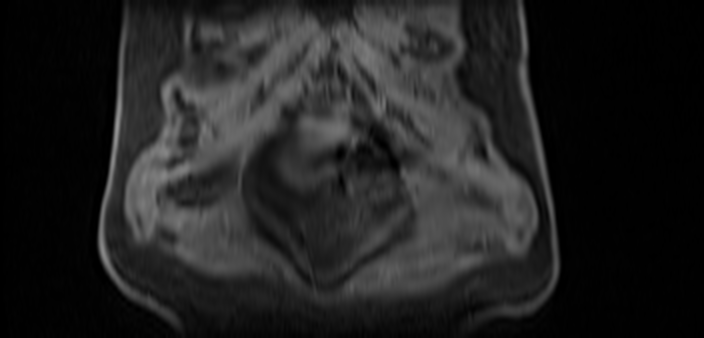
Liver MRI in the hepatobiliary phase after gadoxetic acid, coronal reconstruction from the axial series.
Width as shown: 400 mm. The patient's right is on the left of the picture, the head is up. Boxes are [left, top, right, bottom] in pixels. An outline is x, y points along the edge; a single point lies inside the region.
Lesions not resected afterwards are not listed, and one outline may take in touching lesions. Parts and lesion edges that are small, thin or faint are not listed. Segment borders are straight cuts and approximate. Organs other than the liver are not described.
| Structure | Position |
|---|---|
| segment II (left lateral section, superior) | (332, 130) |
No resected lesion lies on this slice.